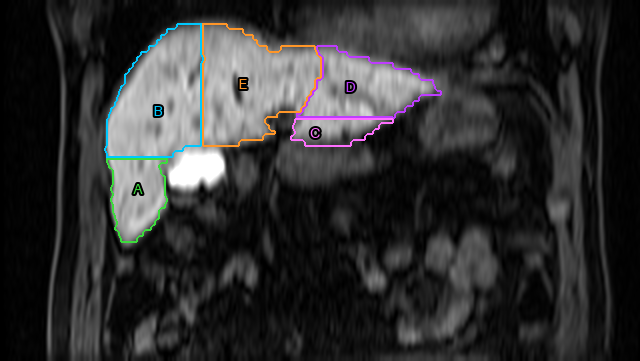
Gd-EOB-DTPA MRI, hepatobiliary phase, before liver resection, coronal reconstruction from the axial series, with regions outlined and lettered.
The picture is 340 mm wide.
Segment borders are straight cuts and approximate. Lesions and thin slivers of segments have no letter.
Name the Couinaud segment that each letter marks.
A: segment V
B: segment VIII
C: segment III
D: segment II
E: segment IV